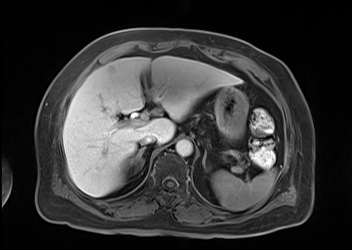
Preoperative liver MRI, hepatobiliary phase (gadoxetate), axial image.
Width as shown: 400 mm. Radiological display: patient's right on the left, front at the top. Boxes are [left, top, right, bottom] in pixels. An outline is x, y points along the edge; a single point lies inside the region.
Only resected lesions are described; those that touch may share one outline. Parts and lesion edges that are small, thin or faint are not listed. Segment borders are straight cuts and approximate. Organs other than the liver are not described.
Segment 1 occupies outline 155,118 167,118 174,125 173,136 163,143 158,143 156,138 149,135 141,137 139,127. Segment 3 is seen at outline 158,56 173,56 199,61 233,74 243,80 243,82 232,85 221,85 216,89 206,92 195,102 181,121 176,121 165,109 162,104 160,94 155,86 152,74 152,63. Segment 4 lies at outline 128,57 150,57 152,60 151,70 148,66 146,66 139,74 138,80 141,88 142,106 135,110 133,110 93,72 103,65. Segment 5: outline 92,73 96,75 132,110 130,112 120,111 116,115 116,122 121,128 138,128 140,139 135,141 63,141 63,128 70,103 78,88. Segment 6 lies at outline 64,142 135,142 136,149 120,165 120,185 106,195 92,196 80,189 71,178 66,160.